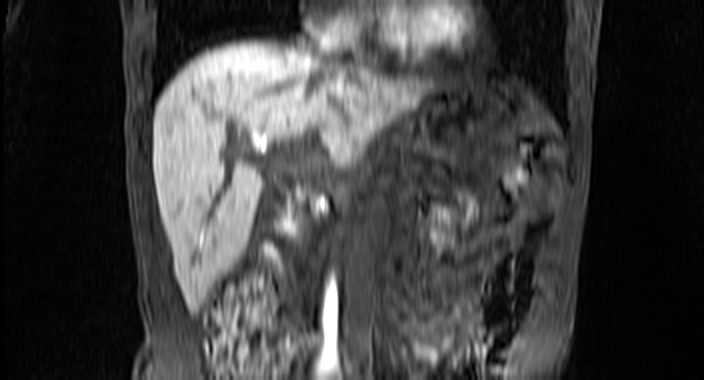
Preoperative liver MRI, hepatobiliary phase (gadoxetate), coronal reconstruction from the axial series.
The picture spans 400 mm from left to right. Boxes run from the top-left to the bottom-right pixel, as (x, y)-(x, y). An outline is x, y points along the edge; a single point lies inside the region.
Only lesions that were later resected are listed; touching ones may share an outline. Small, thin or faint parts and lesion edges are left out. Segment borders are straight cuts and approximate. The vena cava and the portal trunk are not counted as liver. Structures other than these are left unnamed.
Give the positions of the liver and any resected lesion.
The liver occupies outline (225, 42) (270, 42) (273, 48) (297, 48) (320, 58) (325, 69) (383, 79) (432, 79) (433, 88) (418, 105) (389, 120) (365, 156) (348, 168) (263, 178) (247, 246) (190, 310) (160, 220) (152, 122) (174, 75).